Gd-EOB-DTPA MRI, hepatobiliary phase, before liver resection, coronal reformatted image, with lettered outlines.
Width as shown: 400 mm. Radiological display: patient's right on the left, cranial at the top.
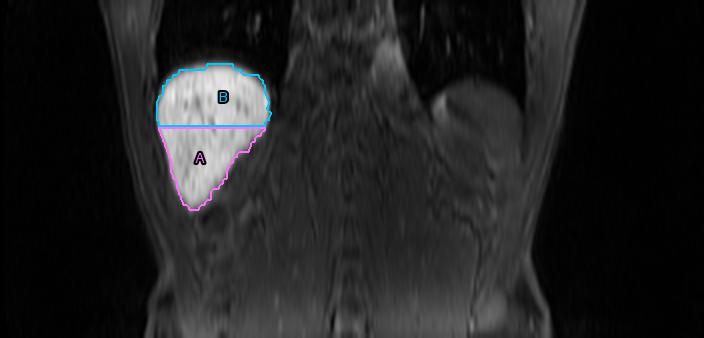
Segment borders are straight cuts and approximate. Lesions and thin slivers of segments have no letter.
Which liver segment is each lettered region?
A: segment VI
B: segment VII